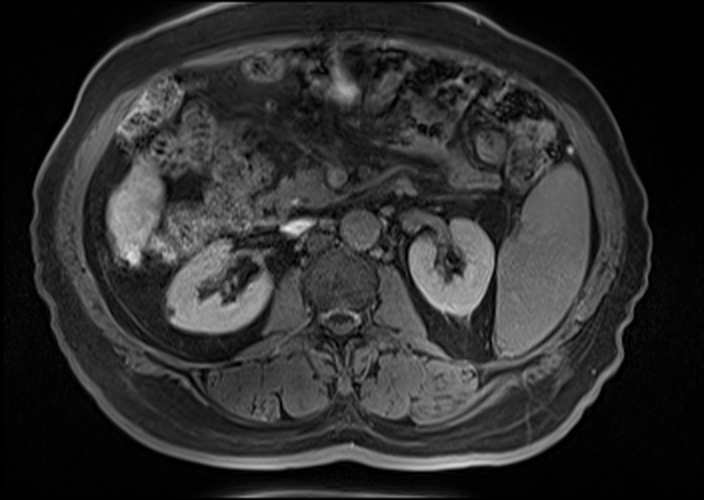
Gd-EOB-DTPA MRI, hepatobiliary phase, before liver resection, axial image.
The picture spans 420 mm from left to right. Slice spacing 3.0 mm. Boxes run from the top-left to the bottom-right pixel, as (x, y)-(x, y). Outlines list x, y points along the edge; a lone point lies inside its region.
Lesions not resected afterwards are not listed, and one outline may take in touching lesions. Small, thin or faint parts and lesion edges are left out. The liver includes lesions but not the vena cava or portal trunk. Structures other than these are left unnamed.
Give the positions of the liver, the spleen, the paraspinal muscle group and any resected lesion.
Liver: outline (138, 160) (149, 164) (163, 182) (163, 211) (143, 241) (116, 249) (116, 236) (108, 223) (106, 210) (108, 202). The spleen occupies outline (562, 166) (575, 170) (585, 190) (583, 265) (579, 266) (573, 293) (547, 329) (521, 349) (508, 349) (498, 339) (502, 258) (512, 238) (522, 231) (522, 210) (532, 190). The right paraspinal muscle group lies at outline (296, 342) (301, 344) (304, 360) (310, 354) (319, 354) (331, 362) (333, 375) (321, 411) (297, 417) (280, 413) (275, 419) (252, 417) (220, 401) (206, 383) (208, 370) (214, 366) (223, 370) (246, 362) (265, 364). The left paraspinal muscle group lies at outline (366, 344) (377, 348) (370, 378) (376, 377) (378, 360) (386, 356) (469, 366) (477, 378) (477, 397) (451, 417) (427, 425) (414, 423) (409, 415) (386, 417) (374, 413) (364, 405) (352, 361).
No lesion that was later resected is cut by this slice.